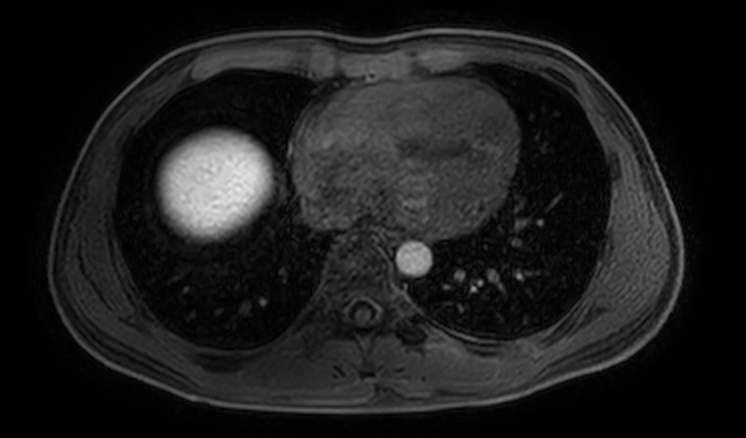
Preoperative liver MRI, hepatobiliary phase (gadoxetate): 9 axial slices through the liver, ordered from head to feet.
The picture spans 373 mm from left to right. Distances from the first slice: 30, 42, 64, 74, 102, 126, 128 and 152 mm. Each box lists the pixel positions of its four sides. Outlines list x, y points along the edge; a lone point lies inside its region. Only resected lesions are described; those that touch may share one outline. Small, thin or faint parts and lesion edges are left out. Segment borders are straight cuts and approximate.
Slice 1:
Seen here: segments 4 and 8.
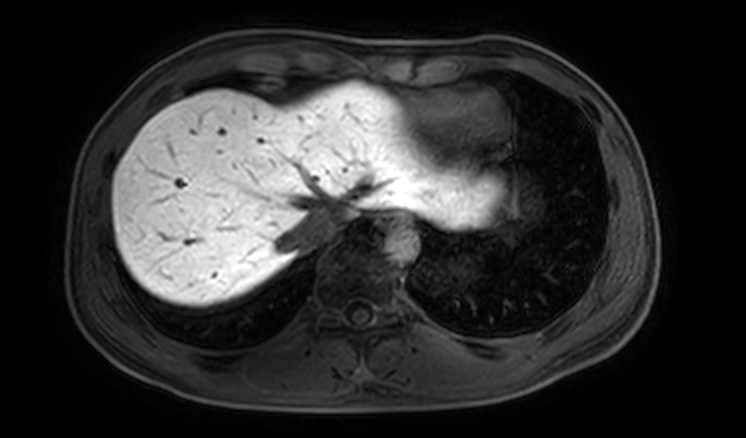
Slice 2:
Seen here: segments 2, 4, 7 and 8.
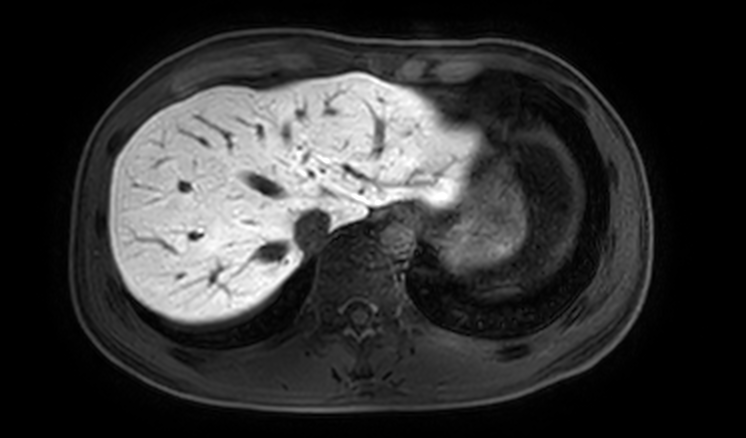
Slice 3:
Seen here: segments 1, 2, 4, 7 and 8.
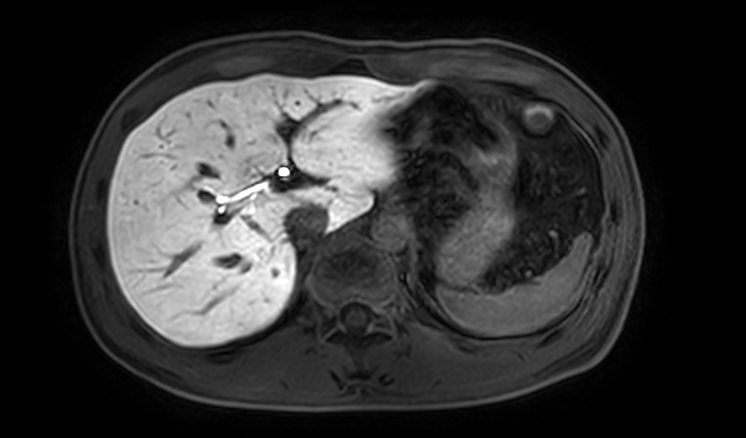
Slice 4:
Seen here: segments 1, 3, 4, 5 and 6.
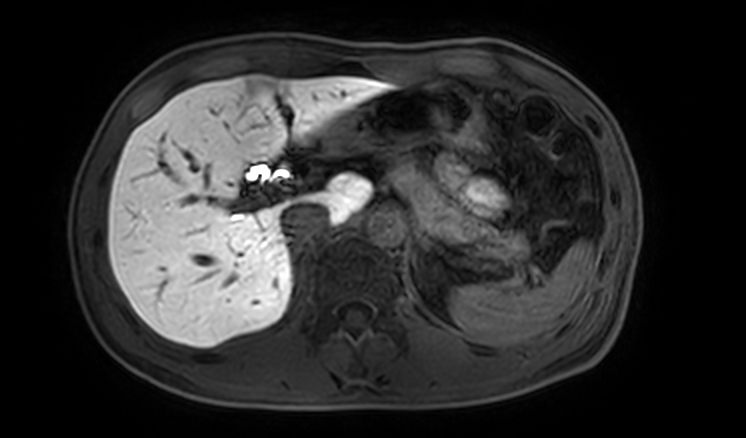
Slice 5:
Seen here: segments 1, 3, 4, 5 and 6.
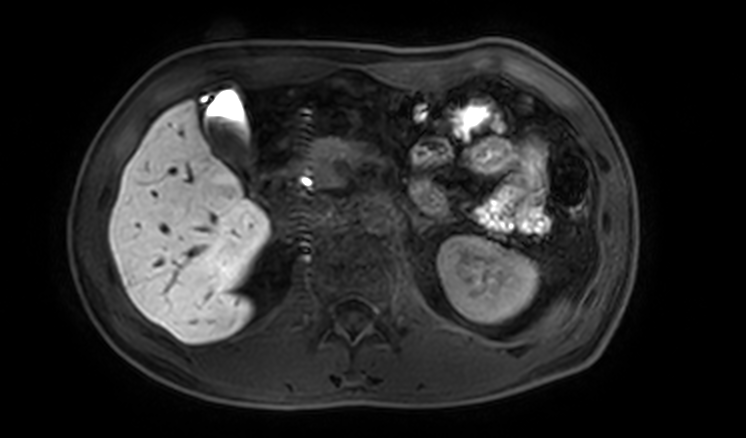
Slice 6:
Seen here: segments 4, 5 and 6.
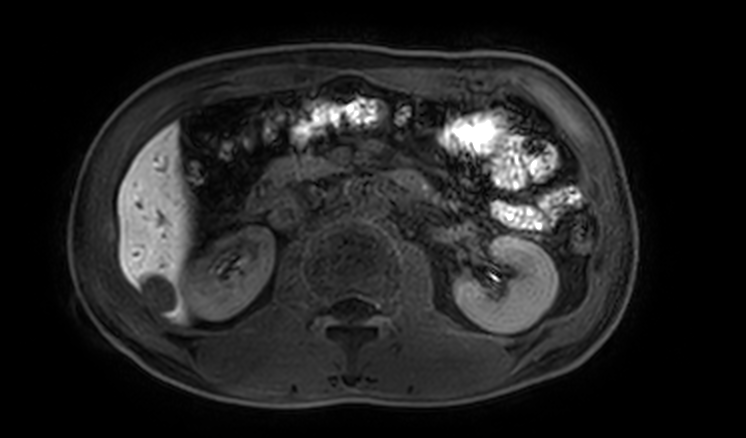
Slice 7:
Seen here: the liver. Focal liver lesion at left=140, top=272, right=177, bottom=311, measuring 22 mm on this slice, hypointense relative to the liver.
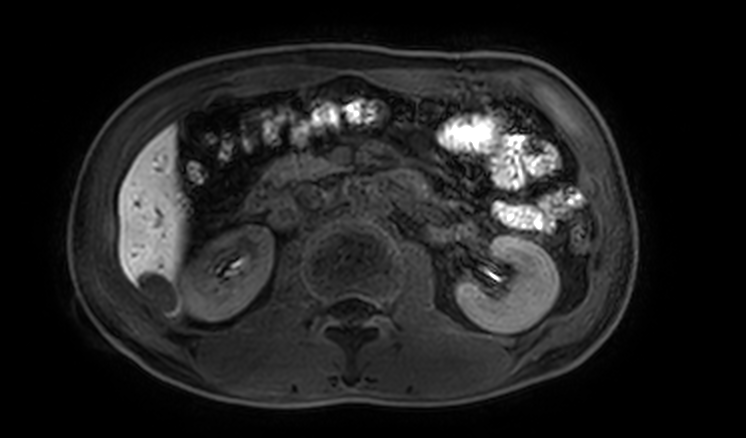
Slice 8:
Seen here: the liver. Focal liver lesion at left=138, top=272, right=177, bottom=313, longest diameter 24 mm here, hypointense to the surrounding liver.
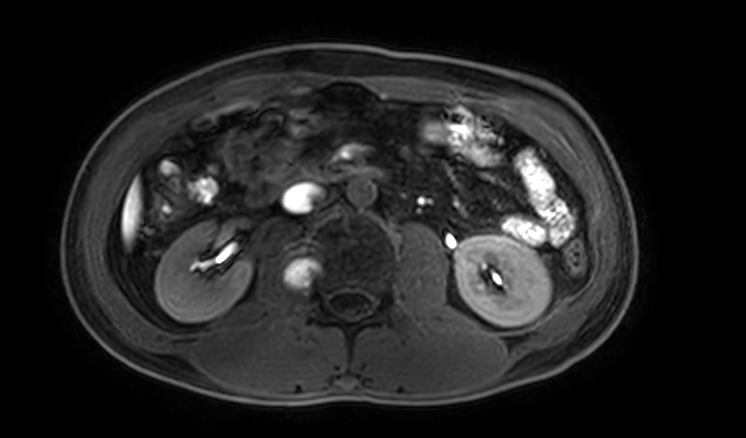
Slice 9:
Seen here: the liver.
Summary: focal liver lesion, up to 26 mm across; later resected. Pathology after resection: malignant liver tumor, subtype not specified. Non-tumoral liver on pathology: fibrosis or cirrhosis.